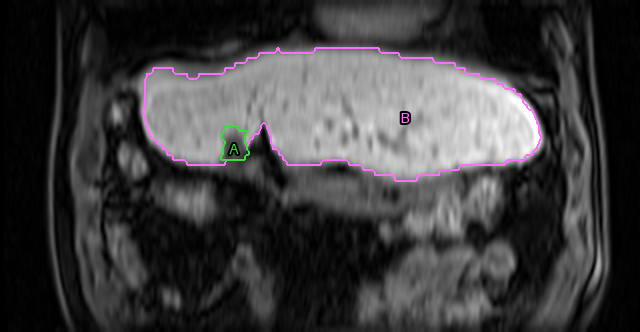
Gd-EOB-DTPA MRI, hepatobiliary phase, before liver resection, coronal reformatted image, with regions outlined and lettered.
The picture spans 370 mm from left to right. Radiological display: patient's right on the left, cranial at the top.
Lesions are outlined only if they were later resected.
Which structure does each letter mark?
A: hepatic lesion (later resected)
B: liver